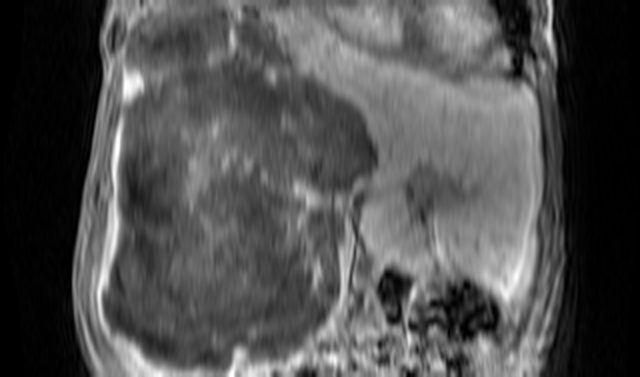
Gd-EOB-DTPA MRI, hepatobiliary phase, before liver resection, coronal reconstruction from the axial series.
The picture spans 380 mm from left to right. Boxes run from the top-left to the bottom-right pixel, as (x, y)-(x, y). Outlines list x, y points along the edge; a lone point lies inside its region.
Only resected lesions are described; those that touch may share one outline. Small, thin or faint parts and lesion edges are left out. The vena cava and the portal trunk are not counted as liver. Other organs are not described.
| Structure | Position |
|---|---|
| liver | (94, 0)-(545, 376) |
| liver lesion | (98, 0)-(377, 376); longest diameter 239 mm here; darker than the surrounding parenchyma |